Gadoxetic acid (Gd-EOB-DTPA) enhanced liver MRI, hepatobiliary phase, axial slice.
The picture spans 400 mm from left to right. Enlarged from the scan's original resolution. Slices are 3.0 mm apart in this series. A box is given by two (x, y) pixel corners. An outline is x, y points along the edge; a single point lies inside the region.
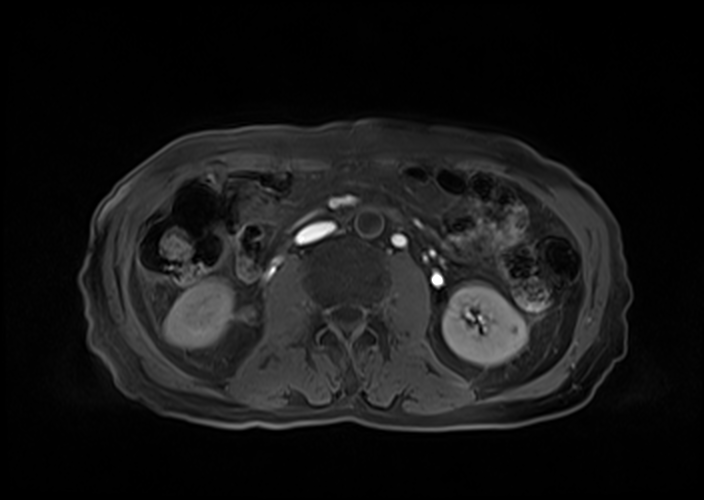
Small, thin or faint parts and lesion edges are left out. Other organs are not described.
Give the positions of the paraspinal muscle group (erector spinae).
The right paraspinal muscle group (erector spinae) is seen at outline (302, 346) (312, 364) (318, 363) (318, 352) (329, 352) (345, 378) (345, 385) (334, 389) (329, 401) (310, 401) (295, 387) (289, 388) (287, 403) (254, 403) (234, 393) (232, 384) (238, 378) (271, 368) (282, 354). The left paraspinal muscle group (erector spinae) lies at outline (396, 348) (408, 360) (427, 364) (430, 372) (461, 382) (475, 394) (475, 399) (453, 411) (418, 411) (404, 407) (402, 402) (412, 399) (407, 391) (398, 391) (389, 403) (372, 401) (368, 360) (378, 352) (385, 352) (391, 358).